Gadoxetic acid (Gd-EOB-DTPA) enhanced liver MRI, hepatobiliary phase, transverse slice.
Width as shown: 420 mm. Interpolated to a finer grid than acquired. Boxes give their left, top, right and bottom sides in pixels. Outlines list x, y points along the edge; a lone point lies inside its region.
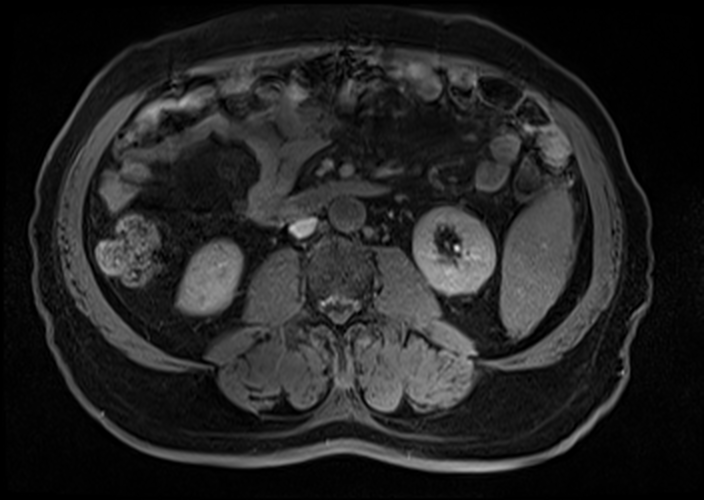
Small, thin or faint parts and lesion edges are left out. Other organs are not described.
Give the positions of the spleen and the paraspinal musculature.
The spleen occupies outline (548, 196) (565, 198) (569, 210) (569, 245) (565, 263) (553, 293) (539, 308) (535, 321) (521, 331) (512, 331) (502, 321) (506, 271) (504, 252) (514, 224). Right paraspinal musculature: outline (274, 334) (288, 354) (314, 338) (325, 340) (325, 393) (311, 409) (298, 409) (285, 395) (276, 395) (269, 411) (246, 411) (218, 389) (220, 368) (235, 366). The left paraspinal musculature lies at outline (388, 330) (397, 330) (402, 350) (417, 336) (427, 340) (430, 350) (473, 360) (469, 391) (429, 413) (416, 411) (407, 395) (395, 411) (374, 409) (358, 385) (364, 370) (356, 359) (356, 344) (373, 336) (373, 348).